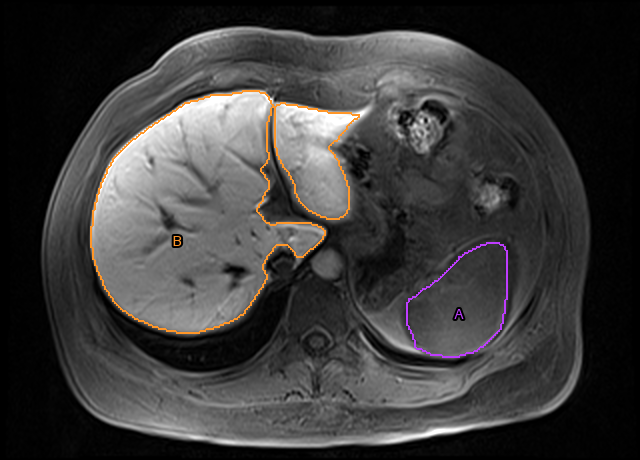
Gd-EOB-DTPA MRI, hepatobiliary phase, before liver resection, axial slice, with lettered outlines.
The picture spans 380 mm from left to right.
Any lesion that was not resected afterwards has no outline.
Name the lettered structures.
A: spleen
B: liver